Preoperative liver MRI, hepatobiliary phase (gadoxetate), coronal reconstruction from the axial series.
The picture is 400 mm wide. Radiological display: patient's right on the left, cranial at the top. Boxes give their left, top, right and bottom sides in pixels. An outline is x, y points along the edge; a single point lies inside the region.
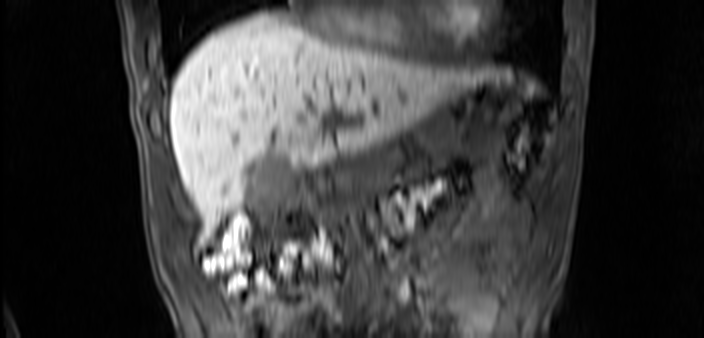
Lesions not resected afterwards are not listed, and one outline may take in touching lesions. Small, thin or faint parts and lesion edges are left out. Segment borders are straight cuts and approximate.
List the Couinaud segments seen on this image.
Segments II, III, IV, V and VIII.
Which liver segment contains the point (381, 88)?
Segment II (left lateral section, superior).
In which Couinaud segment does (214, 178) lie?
Segment V (right anterior section, inferior).